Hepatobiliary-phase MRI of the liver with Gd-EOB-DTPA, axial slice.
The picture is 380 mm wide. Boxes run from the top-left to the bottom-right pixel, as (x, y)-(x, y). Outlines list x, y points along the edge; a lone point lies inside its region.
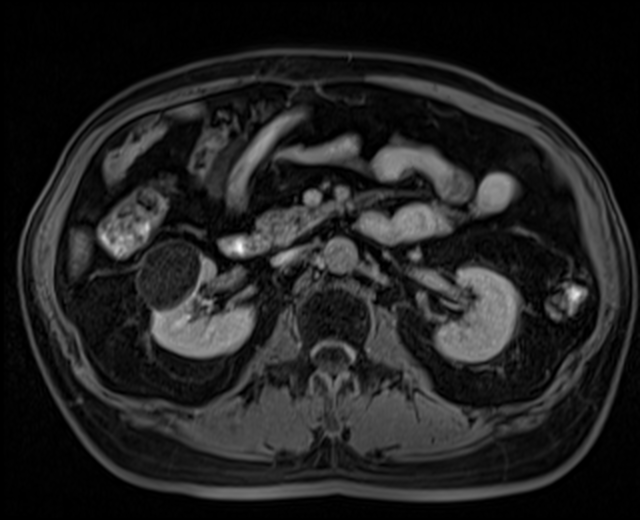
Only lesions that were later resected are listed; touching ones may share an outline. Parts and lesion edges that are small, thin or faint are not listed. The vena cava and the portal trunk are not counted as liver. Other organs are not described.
The liver occupies outline (76, 230) (85, 230) (89, 234) (91, 238) (91, 255) (83, 271) (72, 279) (68, 277) (68, 266) (70, 265) (70, 252) (72, 251) (72, 236). The right paraspinal muscle group (erector spinae) occupies outline (282, 388) (292, 396) (317, 390) (323, 398) (321, 421) (313, 430) (315, 437) (309, 449) (222, 451) (200, 441) (188, 425) (190, 418) (201, 418) (234, 398) (243, 398) (246, 406) (259, 404) (262, 392). Left paraspinal muscle group (erector spinae): outline (352, 390) (374, 396) (382, 392) (401, 394) (412, 408) (421, 396) (440, 408) (459, 412) (470, 426) (477, 424) (479, 433) (469, 445) (449, 453) (390, 453) (389, 447) (358, 451) (350, 443) (350, 426) (340, 413) (342, 400).
No lesion that was later resected is cut by this slice.